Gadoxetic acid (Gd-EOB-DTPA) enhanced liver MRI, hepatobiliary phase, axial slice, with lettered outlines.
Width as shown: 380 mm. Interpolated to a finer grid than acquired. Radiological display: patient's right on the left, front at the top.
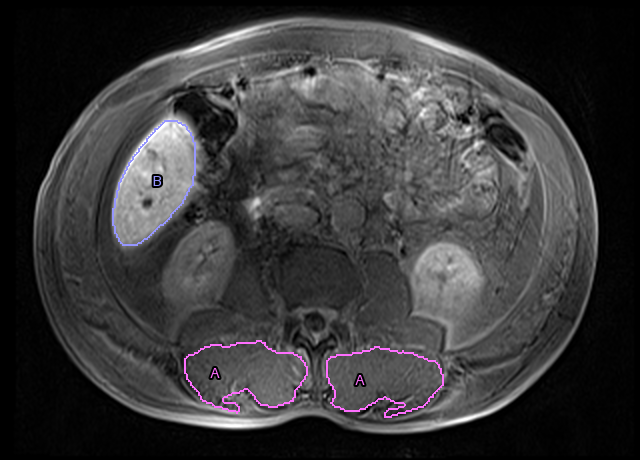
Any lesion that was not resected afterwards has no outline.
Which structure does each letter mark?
A: paraspinal musculature
B: liver